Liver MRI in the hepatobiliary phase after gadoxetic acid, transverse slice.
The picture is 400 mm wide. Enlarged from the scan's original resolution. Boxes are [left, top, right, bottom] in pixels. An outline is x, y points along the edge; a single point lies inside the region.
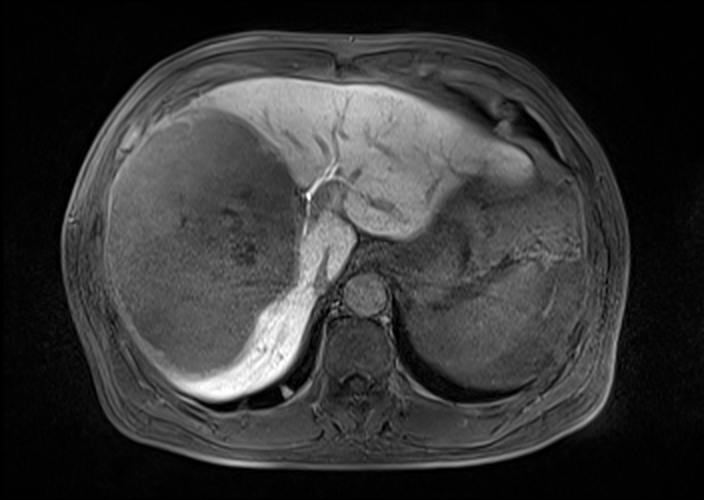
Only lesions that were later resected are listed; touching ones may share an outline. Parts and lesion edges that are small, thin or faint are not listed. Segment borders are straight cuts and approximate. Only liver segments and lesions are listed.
Segment I lies at outline 324,212 341,216 344,222 351,224 355,232 355,243 345,263 331,279 328,279 320,240 312,229. Segment II lies at outline 348,86 383,86 449,112 475,126 488,140 523,154 529,162 529,171 515,179 487,171 462,175 439,200 429,219 405,237 378,235 360,229 346,221 336,207 336,174 350,133. Segment IV occupies outline 264,78 293,78 349,88 349,133 335,179 317,187 310,185 305,195 238,83. Segment VII: outline 312,274 315,274 313,305 299,345 287,367 271,381 229,397 210,397 178,385 158,367 164,360. Segment VIII occupies outline 232,82 241,86 305,196 305,223 315,232 321,248 319,267 315,273 156,365 142,349 120,303 108,259 114,180 130,152 164,116 179,110 190,100. The liver lesion is seen at outline 196,104 245,116 267,132 289,162 301,196 301,251 295,279 259,316 247,353 211,377 180,379 148,353 120,303 110,214 118,180 146,134, lying in segment VIII, 158 mm across on this slice, hypointense to the surrounding liver.